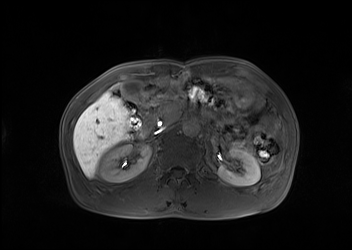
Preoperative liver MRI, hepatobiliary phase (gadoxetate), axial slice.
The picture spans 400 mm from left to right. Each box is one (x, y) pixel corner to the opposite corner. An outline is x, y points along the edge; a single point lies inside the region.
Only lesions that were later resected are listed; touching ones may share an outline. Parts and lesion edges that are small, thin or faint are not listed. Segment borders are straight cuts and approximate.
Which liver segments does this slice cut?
Segments V and VI.
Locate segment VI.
Outline 82,114 123,138 120,142 106,150 100,156 95,173 92,177 88,177 82,170 73,147 74,127.
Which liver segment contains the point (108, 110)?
Segment V.
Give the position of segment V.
Outline 116,83 117,85 110,91 114,96 122,101 123,106 127,110 128,127 125,137 83,113 96,99.